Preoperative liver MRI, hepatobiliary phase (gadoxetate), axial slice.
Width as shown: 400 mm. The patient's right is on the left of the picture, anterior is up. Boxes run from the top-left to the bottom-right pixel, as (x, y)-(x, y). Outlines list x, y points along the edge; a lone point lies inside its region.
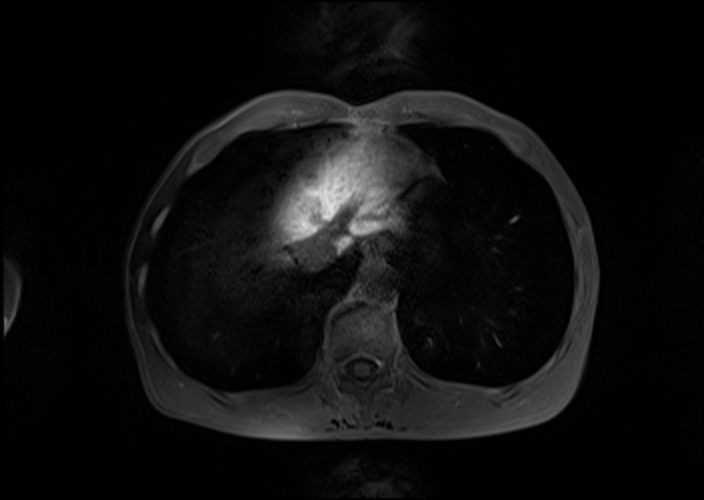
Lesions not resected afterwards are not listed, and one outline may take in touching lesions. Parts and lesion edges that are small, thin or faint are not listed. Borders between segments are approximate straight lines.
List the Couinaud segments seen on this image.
Segments 2, 4 and 8.
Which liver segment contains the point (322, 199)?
Segment 4.
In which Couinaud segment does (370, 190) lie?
Segment 2.
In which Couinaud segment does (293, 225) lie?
Segment 8.